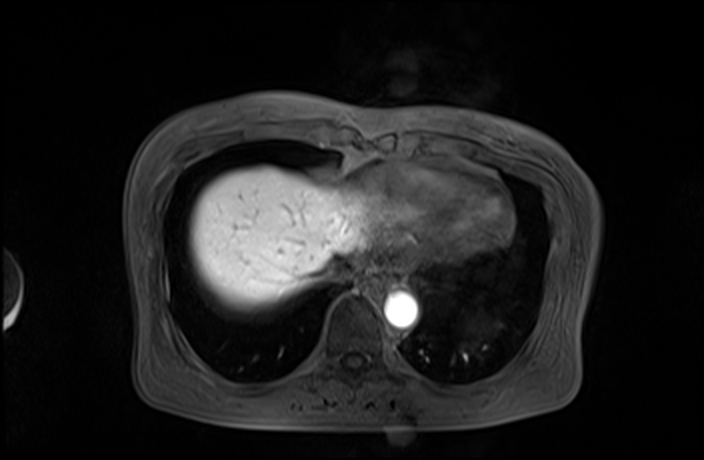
Gadoxetic acid (Gd-EOB-DTPA) enhanced liver MRI, hepatobiliary phase, axial image.
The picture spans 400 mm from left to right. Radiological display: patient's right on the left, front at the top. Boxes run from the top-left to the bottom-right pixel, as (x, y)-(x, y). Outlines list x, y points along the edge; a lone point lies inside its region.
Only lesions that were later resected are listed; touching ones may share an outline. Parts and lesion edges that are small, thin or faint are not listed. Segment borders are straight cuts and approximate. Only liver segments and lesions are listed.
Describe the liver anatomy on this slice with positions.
Segment II (left lateral section, superior): (340, 194)-(367, 253). Segment IV (left medial section): outline (258, 166) (293, 174) (320, 190) (339, 194) (343, 253) (328, 253) (234, 173) (234, 170). Segment VII (right posterior section, superior) is seen at (202, 276)-(311, 307). Segment VIII (right anterior section, superior): outline (226, 172) (233, 172) (331, 257) (311, 275) (202, 275) (194, 263) (190, 245) (192, 212) (202, 190).
No resected lesion lies on this slice.